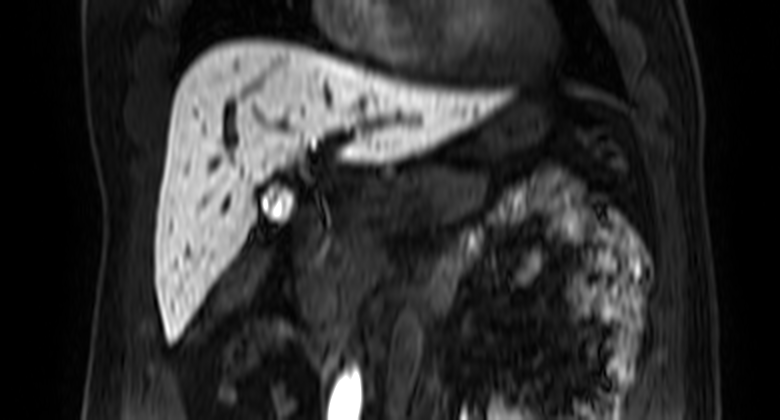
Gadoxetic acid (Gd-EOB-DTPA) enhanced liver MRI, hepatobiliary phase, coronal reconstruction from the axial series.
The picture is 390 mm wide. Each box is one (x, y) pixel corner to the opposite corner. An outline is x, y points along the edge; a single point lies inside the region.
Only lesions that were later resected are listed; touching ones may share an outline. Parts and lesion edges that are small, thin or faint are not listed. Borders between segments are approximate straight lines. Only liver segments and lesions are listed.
Segment II (left lateral section, superior): (362, 103). Segment III (left lateral section, inferior) lies at (357, 151). Segment IV (left medial section) lies at (304, 107). Segment V (right anterior section, inferior) lies at (204, 213). Segment VIII (right anterior section, superior) lies at (228, 112).
No lesion that was later resected is cut by this slice.